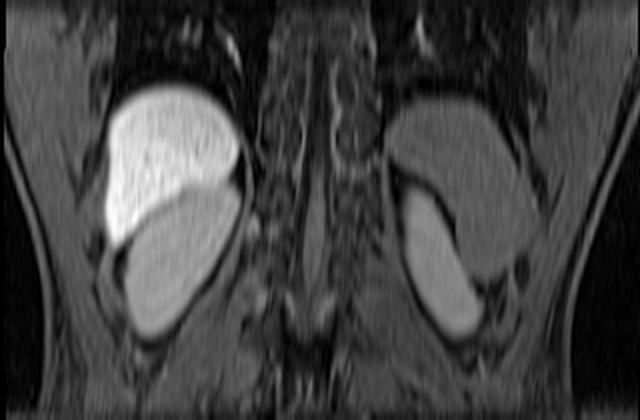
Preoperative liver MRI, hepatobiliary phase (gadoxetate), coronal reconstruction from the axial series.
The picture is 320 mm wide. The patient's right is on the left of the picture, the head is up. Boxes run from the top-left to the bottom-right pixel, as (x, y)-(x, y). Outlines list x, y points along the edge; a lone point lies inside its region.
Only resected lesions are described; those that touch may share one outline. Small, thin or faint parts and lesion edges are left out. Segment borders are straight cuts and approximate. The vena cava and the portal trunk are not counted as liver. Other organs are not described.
Findings:
- Liver: outline (141, 91) (200, 91) (229, 120) (237, 152) (218, 188) (181, 188) (168, 202) (147, 209) (134, 230) (127, 230) (124, 237) (111, 237) (106, 222) (112, 166) (110, 127) (122, 106) (128, 105) (131, 98) (138, 98)
- Spleen: outline (423, 105) (468, 105) (480, 112) (513, 162) (529, 222) (519, 225) (515, 250) (505, 253) (503, 271) (490, 279) (479, 279) (462, 257) (458, 218) (446, 197) (424, 174) (409, 174) (392, 152) (398, 120)
No lesion that was later resected is cut by this slice.